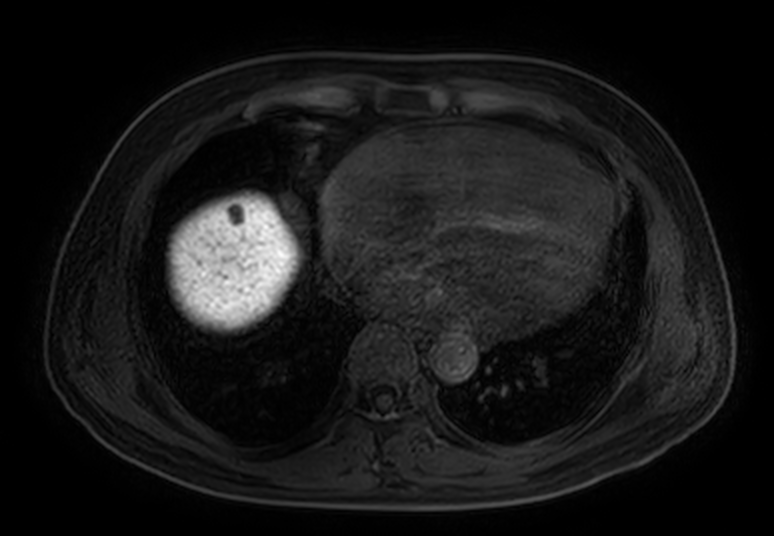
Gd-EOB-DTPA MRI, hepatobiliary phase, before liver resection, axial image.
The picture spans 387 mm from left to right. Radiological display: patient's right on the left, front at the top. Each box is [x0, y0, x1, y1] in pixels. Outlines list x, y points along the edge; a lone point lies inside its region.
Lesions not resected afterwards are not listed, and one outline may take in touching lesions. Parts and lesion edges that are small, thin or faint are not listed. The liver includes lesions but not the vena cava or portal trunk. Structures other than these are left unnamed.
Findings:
- Liver: outline 238,188 257,188 278,202 289,204 289,219 295,226 291,234 293,267 287,291 277,303 257,321 224,331 196,321 178,303 170,275 170,250 180,222 185,222 206,202